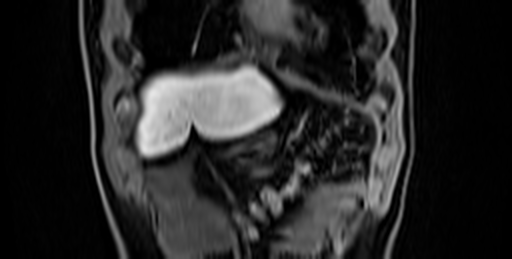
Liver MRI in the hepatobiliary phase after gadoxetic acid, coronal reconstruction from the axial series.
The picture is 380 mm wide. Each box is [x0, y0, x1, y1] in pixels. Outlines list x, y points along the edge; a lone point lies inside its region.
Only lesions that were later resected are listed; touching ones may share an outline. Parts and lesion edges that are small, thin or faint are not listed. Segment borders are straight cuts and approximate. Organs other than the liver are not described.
Segment II lies at [212, 65, 269, 84]. Segment III lies at [192, 85, 281, 137]. Segment IV: outline 167,73 178,73 181,77 196,77 199,73 217,75 193,106 185,140 166,153 143,153 138,144 138,126 144,112 142,94 151,81.